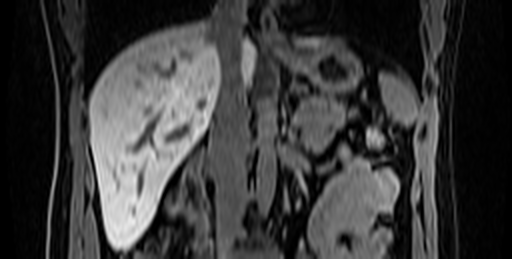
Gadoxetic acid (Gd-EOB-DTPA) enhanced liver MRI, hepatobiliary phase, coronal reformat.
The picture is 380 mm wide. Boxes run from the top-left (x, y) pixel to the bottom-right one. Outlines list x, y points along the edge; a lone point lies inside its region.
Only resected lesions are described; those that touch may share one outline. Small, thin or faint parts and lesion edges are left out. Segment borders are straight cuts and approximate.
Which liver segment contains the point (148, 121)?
Segment V (right anterior section, inferior).
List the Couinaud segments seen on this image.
Segments I, II, V, VI and VIII.